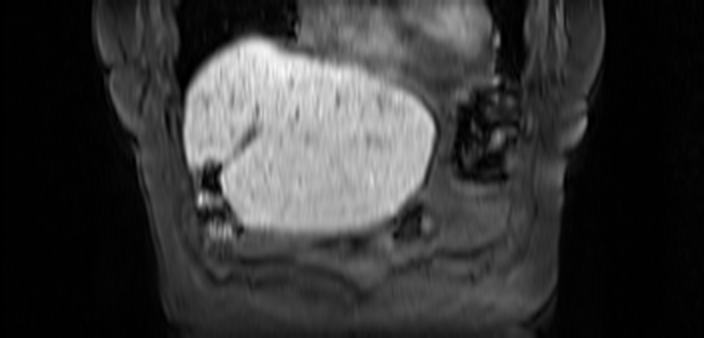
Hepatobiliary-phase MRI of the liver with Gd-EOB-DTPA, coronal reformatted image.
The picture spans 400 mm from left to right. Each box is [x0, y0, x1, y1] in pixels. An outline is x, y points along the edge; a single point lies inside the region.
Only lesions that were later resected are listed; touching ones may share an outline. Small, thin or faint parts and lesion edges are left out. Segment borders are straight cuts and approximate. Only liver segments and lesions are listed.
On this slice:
- S2: outline 308,58 311,63 358,63 369,74 388,79 391,85 406,90 419,101 423,110 272,110 277,100 282,100 295,84 300,83
- S3: outline 265,111 426,111 433,135 419,188 390,216 384,216 382,221 371,221 368,226 339,226 336,231 245,226 230,209 228,196 222,194 220,175 224,165 254,141 258,130 256,122
- S4: outline 247,37 262,37 281,53 307,58 299,83 257,117 229,157 207,157 204,163 193,163 184,130 190,85 211,58